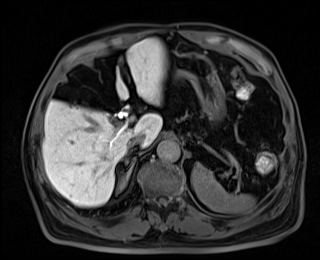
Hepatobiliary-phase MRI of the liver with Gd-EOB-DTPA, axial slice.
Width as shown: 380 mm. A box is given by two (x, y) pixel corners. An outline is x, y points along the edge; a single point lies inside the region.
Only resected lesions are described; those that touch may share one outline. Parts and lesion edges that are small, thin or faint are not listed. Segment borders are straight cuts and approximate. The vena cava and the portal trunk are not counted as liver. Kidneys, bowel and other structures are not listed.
The liver lies at (42, 100)-(162, 206) and (115, 65)-(128, 99) and (125, 35)-(168, 106). The spleen occupies outline (196, 163) (200, 163) (204, 169) (211, 172) (211, 177) (229, 196) (237, 197) (248, 195) (254, 199) (255, 203) (250, 208) (239, 212) (221, 212) (209, 207) (198, 197) (192, 183) (192, 174).
No lesion that was later resected is cut by this slice.